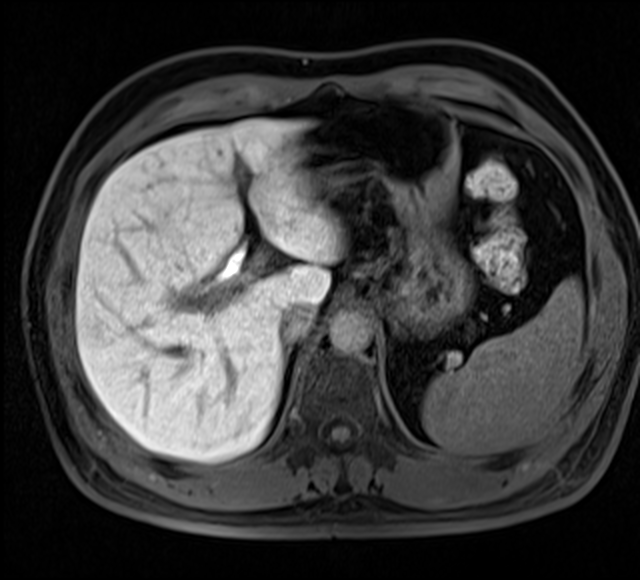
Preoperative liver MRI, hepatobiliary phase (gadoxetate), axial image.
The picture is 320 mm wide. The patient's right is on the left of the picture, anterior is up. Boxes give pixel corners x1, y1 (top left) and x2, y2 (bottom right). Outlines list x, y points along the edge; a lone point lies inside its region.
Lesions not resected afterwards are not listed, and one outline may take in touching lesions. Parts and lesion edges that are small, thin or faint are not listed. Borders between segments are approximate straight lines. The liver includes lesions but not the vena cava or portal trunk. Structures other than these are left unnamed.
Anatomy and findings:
- Liver: x1=76 y1=118 x2=337 y2=461
- Spleen: x1=424 y1=280 x2=579 y2=451
- Focal liver lesion: x1=82 y1=316 x2=115 y2=349; in segment VIII; 19 mm across on this slice